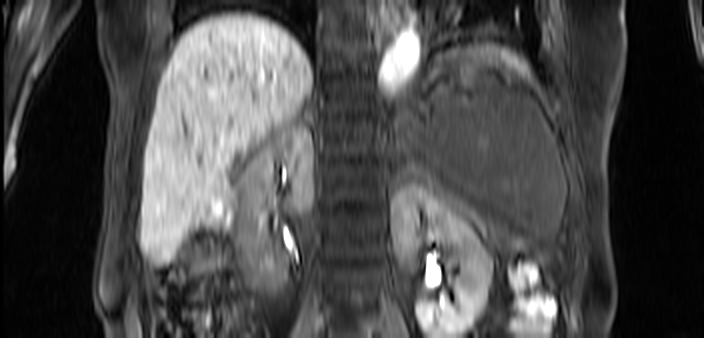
Gadoxetic acid (Gd-EOB-DTPA) enhanced liver MRI, hepatobiliary phase, coronal reformat.
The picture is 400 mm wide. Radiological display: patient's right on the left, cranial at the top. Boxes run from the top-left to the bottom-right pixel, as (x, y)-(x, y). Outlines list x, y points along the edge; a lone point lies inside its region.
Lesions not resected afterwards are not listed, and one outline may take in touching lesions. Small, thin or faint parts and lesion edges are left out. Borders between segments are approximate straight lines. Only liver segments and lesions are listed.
Segment II lies at (521, 61). Segment VI is seen at outline (150, 127) (269, 127) (264, 136) (257, 136) (237, 152) (225, 170) (223, 178) (231, 202) (227, 220) (214, 226) (206, 221) (191, 226) (170, 263) (149, 263) (140, 241). Segment VII: outline (234, 11) (262, 16) (272, 26) (286, 32) (299, 48) (311, 70) (309, 93) (301, 109) (287, 115) (280, 126) (150, 126) (158, 85) (162, 83) (180, 38) (197, 21) (208, 21) (211, 16) (232, 16).